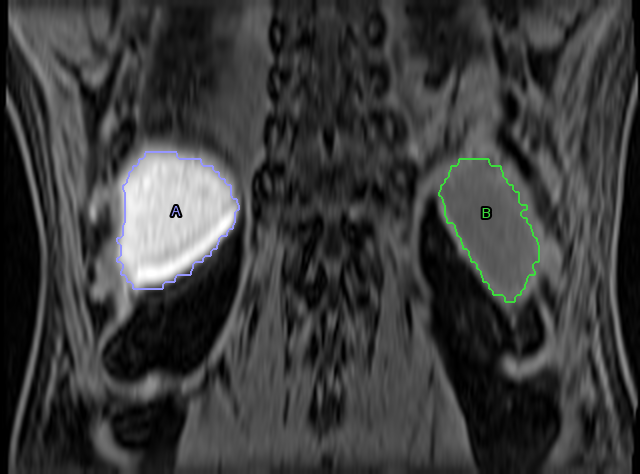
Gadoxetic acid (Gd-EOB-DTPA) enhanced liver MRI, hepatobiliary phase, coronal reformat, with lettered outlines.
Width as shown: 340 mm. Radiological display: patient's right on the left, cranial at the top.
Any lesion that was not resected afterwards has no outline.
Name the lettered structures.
A: liver
B: spleen